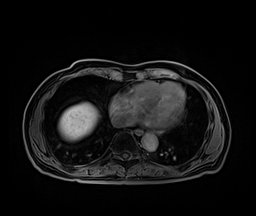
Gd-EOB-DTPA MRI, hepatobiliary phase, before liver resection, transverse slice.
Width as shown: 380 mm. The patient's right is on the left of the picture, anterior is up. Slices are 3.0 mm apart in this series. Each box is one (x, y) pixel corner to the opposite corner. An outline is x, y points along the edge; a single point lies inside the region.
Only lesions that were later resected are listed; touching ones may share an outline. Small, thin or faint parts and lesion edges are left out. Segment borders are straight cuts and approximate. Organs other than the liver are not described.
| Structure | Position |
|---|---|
| segment VII | (70, 133) |
| segment VIII | (84, 114) |
This slice passes through no resected lesion.